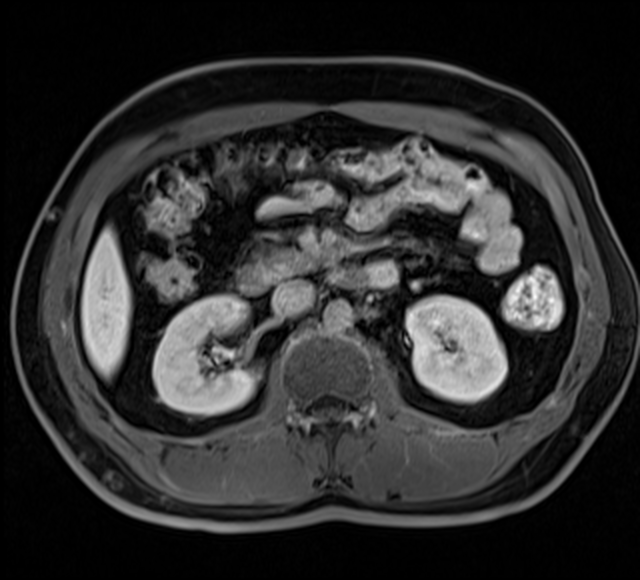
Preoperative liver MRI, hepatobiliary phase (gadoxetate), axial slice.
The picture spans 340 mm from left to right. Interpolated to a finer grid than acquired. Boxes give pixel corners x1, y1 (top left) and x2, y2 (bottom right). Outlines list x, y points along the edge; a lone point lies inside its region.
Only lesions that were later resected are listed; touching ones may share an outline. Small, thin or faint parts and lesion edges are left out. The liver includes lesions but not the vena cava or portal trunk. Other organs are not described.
{"liver": "x1=82 y1=230 x2=127 y2=373", "right paraspinal muscle group": "x1=162 y1=430 x2=321 y2=501", "left paraspinal muscle group": "x1=340 y1=428 x2=495 y2=501"}